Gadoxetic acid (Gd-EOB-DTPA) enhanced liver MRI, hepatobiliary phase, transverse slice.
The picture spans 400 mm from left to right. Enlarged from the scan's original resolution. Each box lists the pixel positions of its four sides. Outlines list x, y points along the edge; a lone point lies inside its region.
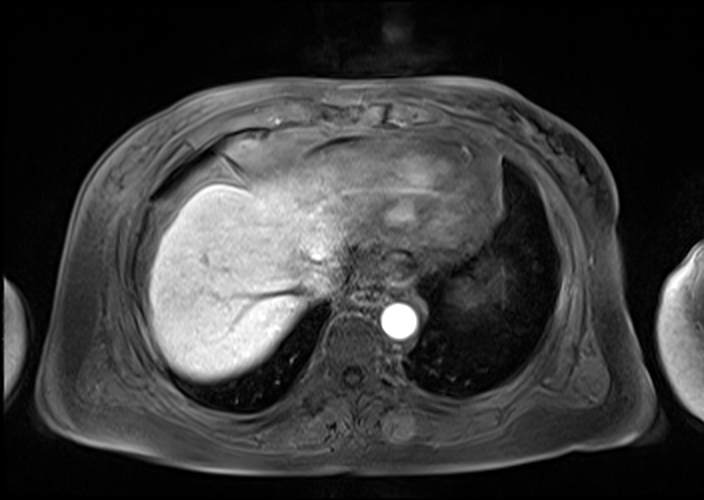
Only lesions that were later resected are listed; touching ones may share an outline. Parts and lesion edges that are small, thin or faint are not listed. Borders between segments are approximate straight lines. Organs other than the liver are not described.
{"S1": "outline (318, 276) (329, 276) (331, 278) (331, 291) (327, 295) (314, 297) (314, 288) (312, 287) (312, 284) (316, 281)", "S2": "outline (318, 172) (327, 172) (347, 190) (353, 202) (353, 217) (347, 232) (347, 241) (343, 242) (335, 256) (337, 261) (312, 283) (310, 174)", "S4": "outline (284, 172) (313, 172) (309, 174) (309, 279) (303, 283) (270, 261) (265, 253) (240, 239) (237, 233) (210, 221) (199, 207) (190, 203) (202, 188) (212, 184) (251, 190)", "S7": "outline (284, 294) (293, 294) (303, 300) (297, 317) (257, 363) (233, 375) (204, 379) (182, 371) (166, 357) (158, 343) (152, 316) (229, 306) (230, 302)", "S8": "outline (184, 204) (193, 204) (210, 222) (237, 234) (248, 246) (265, 254) (270, 262) (295, 276) (299, 285) (290, 287) (289, 293) (283, 295) (154, 315) (148, 295) (150, 270) (164, 232)"}
No resected lesion lies on this slice.